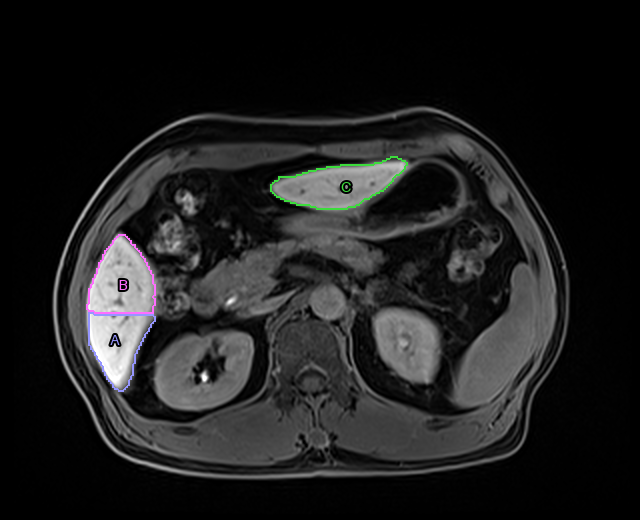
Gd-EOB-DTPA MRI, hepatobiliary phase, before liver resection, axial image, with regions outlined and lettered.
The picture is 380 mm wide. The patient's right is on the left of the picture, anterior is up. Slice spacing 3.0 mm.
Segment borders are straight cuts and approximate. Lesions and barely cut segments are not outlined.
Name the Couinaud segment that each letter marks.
A: S6
B: S5
C: S3